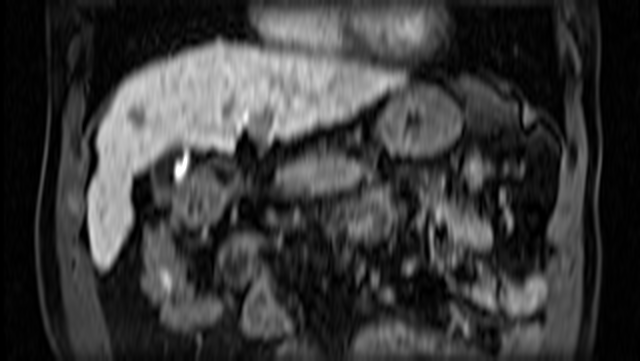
Hepatobiliary-phase MRI of the liver with Gd-EOB-DTPA, coronal reformatted image.
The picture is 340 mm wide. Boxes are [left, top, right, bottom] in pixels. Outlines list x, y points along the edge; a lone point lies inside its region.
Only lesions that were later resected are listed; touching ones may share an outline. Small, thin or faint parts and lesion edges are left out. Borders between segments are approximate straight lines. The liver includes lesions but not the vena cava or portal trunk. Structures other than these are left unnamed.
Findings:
- Liver: outline 193,45 334,56 337,62 402,73 403,83 383,89 347,117 313,123 300,134 273,134 270,114 263,112 235,131 230,151 173,140 131,176 131,224 103,270 88,229 102,119 131,73
- Focal liver lesion: [126, 102, 147, 129]; lying in S8; measuring 17 mm on this slice; darker than the surrounding parenchyma